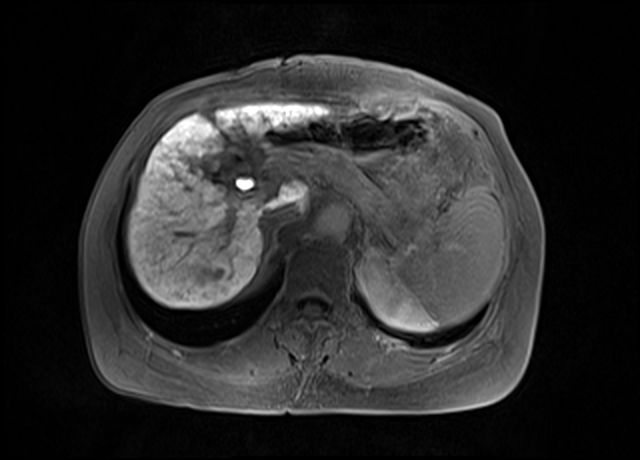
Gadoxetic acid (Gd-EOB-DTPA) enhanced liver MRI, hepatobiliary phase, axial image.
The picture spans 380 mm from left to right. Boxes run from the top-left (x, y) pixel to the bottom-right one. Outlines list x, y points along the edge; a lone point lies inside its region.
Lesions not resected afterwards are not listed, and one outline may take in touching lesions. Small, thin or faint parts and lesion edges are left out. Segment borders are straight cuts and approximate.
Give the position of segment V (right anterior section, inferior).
Outline 158,144 175,150 192,174 217,190 219,199 227,206 227,221 130,231 130,216 138,201 140,182 150,154 and outline 244,204 253,204 259,210 259,217 257,219 240,219 239,221 234,221 232,216 236,213 236,210.
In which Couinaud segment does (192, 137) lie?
Segment IV (left medial section).
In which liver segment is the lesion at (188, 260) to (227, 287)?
Segment VI.
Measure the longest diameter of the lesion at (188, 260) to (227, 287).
About 24 mm.
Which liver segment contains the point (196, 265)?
Segment VI (right posterior section, inferior).
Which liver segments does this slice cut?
Segments I, III, IV, V and VI.
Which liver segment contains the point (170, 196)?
Segment V (right anterior section, inferior).